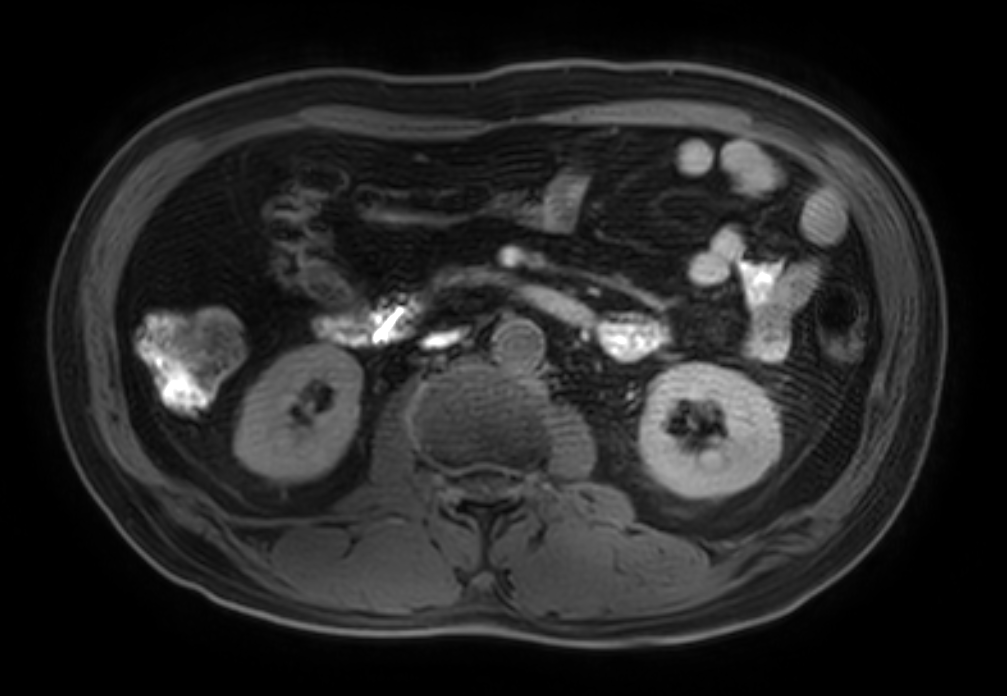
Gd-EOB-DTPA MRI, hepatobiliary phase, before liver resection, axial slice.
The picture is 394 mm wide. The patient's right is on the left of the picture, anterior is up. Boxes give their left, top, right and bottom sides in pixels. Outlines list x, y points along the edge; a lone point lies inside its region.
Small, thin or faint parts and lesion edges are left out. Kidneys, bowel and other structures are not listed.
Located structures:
- Right paraspinal musculature: left=273, top=516, right=478, bottom=612
- Left paraspinal musculature: left=491, top=500, right=712, bottom=614